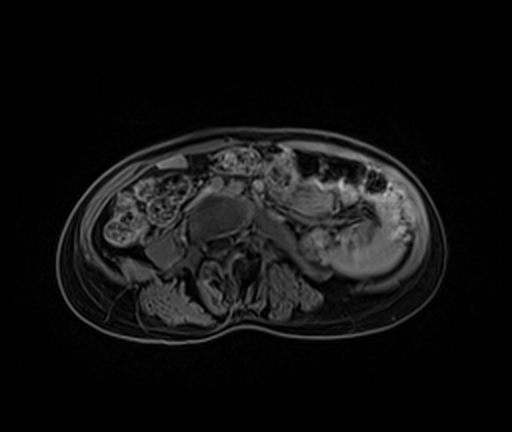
Preoperative liver MRI, hepatobiliary phase (gadoxetate), axial image.
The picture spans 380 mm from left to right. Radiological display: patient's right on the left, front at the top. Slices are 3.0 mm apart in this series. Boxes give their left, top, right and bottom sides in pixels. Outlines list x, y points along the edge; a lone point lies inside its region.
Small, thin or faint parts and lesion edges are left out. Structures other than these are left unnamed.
{"right paraspinal musculature": "left=140, top=276, right=225, bottom=325", "left paraspinal musculature": "left=246, top=264, right=323, bottom=321"}